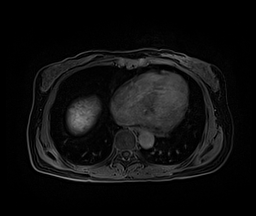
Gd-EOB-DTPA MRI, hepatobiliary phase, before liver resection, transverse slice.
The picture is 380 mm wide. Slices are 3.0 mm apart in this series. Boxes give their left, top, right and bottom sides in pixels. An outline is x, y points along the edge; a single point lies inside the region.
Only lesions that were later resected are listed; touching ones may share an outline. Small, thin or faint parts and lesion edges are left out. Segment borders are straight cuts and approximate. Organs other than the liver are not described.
{"segment IV": "outline (92, 99) (93, 100) (95, 100) (95, 101) (97, 104) (96, 106) (92, 105) (89, 103) (87, 103) (86, 102) (84, 102) (88, 100) (91, 100)", "segment VIII": "left=69, top=102, right=97, bottom=128"}
This slice passes through no resected lesion.